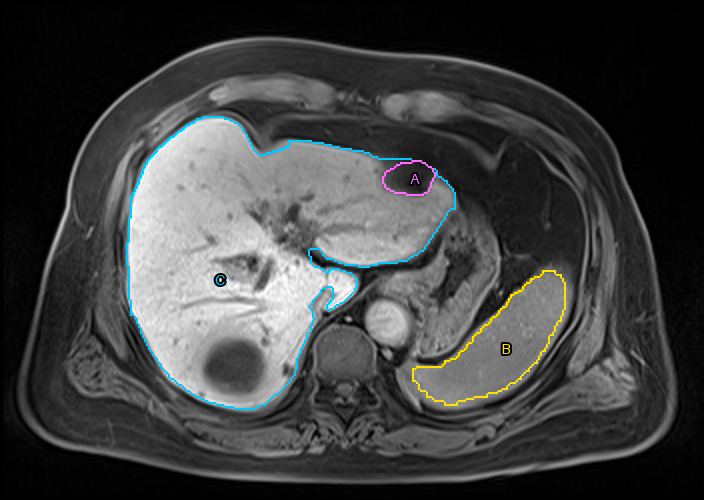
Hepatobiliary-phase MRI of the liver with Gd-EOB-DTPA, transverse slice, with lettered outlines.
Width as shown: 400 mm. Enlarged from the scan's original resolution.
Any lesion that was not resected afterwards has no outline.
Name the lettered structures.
A: liver lesion (later resected)
B: spleen
C: liver